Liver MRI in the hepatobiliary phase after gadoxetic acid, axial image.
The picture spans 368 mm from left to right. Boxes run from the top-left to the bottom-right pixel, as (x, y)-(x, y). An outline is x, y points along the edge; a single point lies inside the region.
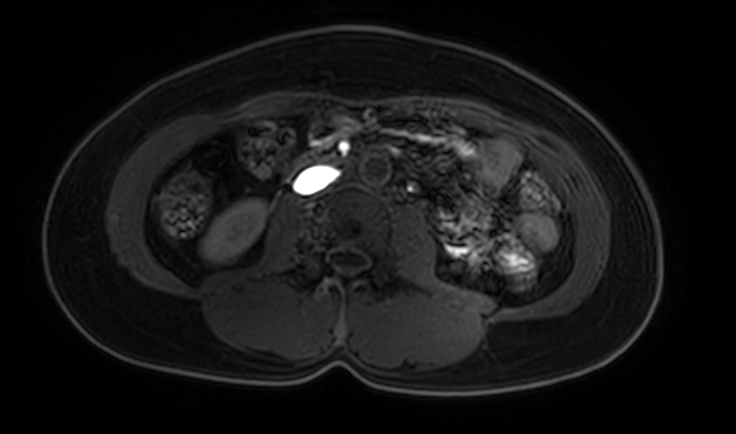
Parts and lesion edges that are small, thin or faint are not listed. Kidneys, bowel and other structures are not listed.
{"right back muscle group (paraspinal)": "outline (262, 278) (283, 278) (310, 302) (322, 292) (333, 294) (337, 319) (329, 328) (331, 337) (323, 349) (305, 357) (280, 357) (251, 347) (232, 347) (208, 329) (204, 321) (206, 298) (216, 290)", "left back muscle group (paraspinal)": "outline (402, 288) (428, 296) (445, 296) (450, 302) (475, 310) (483, 324) (477, 347) (467, 357) (429, 371) (420, 371) (413, 363) (380, 367) (360, 357) (350, 347) (350, 340) (354, 339) (350, 327) (354, 294) (371, 292) (389, 298)"}